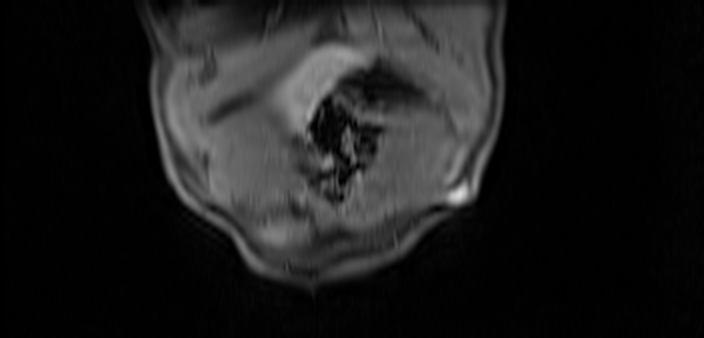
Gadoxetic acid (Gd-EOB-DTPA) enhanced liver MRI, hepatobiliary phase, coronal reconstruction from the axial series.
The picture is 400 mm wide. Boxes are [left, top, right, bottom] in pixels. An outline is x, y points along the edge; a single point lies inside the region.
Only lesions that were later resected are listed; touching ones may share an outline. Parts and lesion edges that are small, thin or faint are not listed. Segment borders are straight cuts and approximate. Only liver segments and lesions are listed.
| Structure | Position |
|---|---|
| Couinaud segment II | (315, 75) |
| Couinaud segment III | (298, 108) |